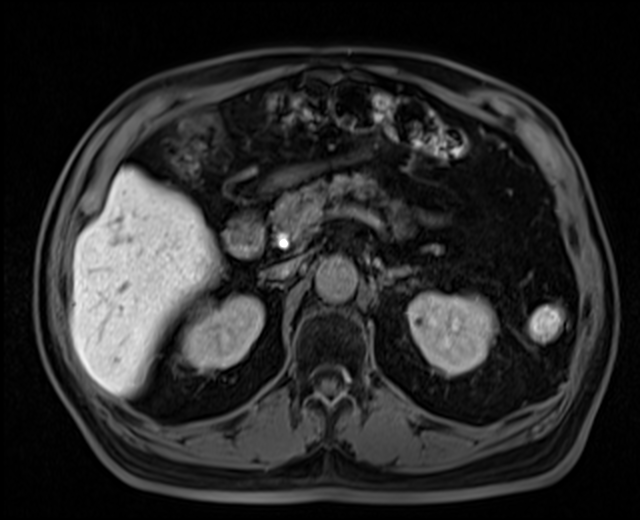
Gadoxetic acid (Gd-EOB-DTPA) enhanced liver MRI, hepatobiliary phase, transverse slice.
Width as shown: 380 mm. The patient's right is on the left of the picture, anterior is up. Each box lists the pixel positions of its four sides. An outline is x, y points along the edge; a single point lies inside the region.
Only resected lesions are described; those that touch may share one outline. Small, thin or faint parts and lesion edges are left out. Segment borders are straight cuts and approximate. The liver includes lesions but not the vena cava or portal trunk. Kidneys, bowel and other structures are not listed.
The liver is seen at outline (124, 166) (137, 166) (154, 180) (187, 194) (211, 234) (217, 269) (209, 283) (183, 306) (171, 322) (145, 379) (131, 391) (106, 391) (82, 363) (72, 339) (74, 258) (78, 238) (104, 213) (114, 176). The right paraspinal muscle group (erector spinae) occupies outline (282, 400) (289, 400) (289, 425) (292, 428) (300, 425) (300, 412) (308, 406) (323, 416) (319, 437) (308, 441) (305, 449) (291, 459) (238, 461) (208, 455) (186, 445) (188, 438) (199, 438) (212, 432) (239, 440) (260, 414). The left paraspinal muscle group (erector spinae) lies at outline (376, 400) (387, 400) (390, 406) (403, 412) (411, 420) (416, 436) (429, 430) (465, 438) (471, 447) (461, 455) (439, 463) (404, 465) (362, 459) (338, 439) (336, 424) (344, 412) (356, 408) (361, 410) (359, 421) (367, 424).
No lesion that was later resected is cut by this slice.